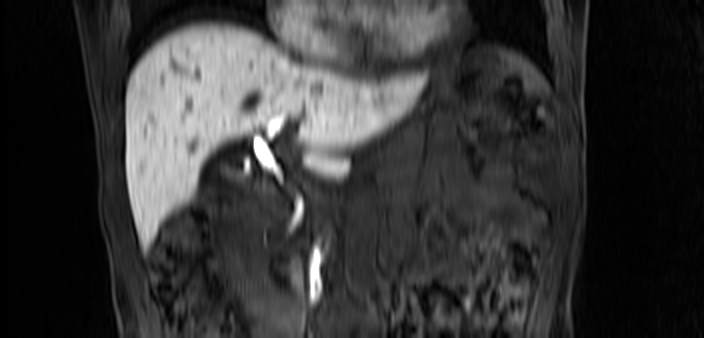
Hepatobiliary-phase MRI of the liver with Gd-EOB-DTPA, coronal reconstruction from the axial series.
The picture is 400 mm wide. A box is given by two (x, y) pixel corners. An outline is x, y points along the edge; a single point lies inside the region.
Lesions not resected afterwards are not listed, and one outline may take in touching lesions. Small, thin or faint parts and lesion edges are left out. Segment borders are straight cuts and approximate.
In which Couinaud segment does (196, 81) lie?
S8.
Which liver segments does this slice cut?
S1, S2, S3, S4, S5 and S8.
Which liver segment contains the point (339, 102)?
S2.
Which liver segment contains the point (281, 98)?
S4.
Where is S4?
Outline (263, 42) (289, 63) (321, 74) (309, 85) (315, 91) (313, 109) (296, 126) (283, 128) (293, 132) (292, 142) (242, 141) (248, 133) (238, 122) (252, 109) (248, 101) (252, 85) (260, 77).